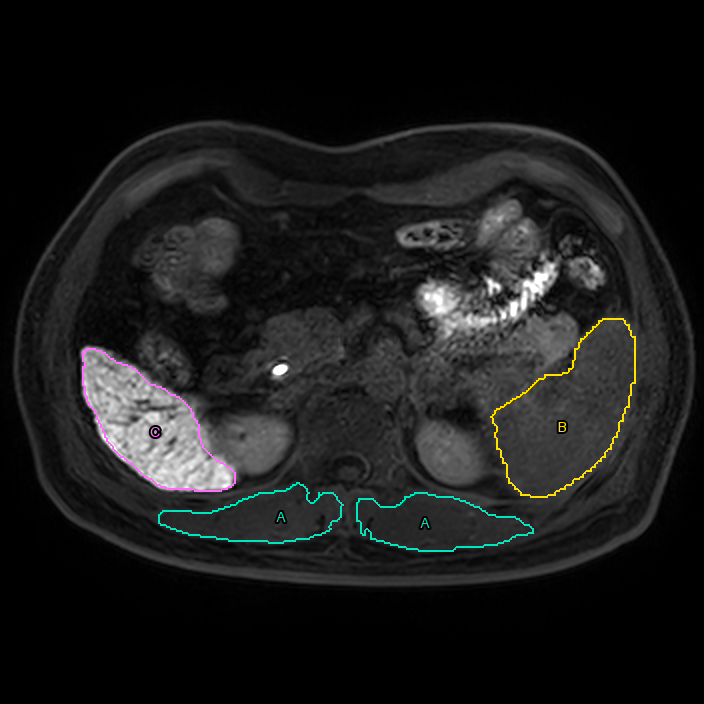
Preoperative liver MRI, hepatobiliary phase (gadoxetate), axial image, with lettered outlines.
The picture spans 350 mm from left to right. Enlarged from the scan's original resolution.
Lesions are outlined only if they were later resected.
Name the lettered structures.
A: paraspinal musculature
B: spleen
C: liver